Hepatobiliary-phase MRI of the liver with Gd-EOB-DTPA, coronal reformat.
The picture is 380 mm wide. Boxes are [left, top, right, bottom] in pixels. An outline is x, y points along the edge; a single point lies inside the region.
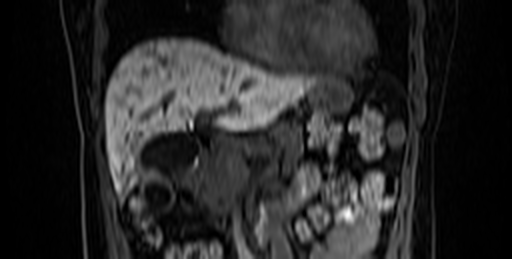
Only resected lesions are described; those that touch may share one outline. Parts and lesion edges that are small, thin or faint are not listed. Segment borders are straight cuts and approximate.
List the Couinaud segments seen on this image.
Couinaud segments II, III, IV, V and VIII.
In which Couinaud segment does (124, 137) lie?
Couinaud segment V.